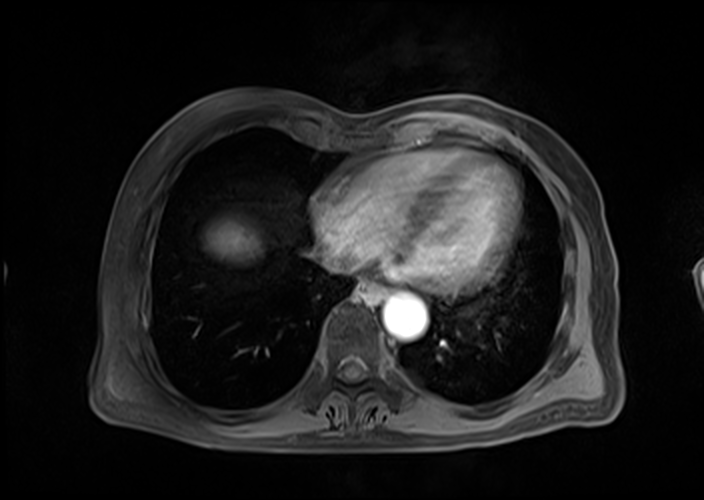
Gd-EOB-DTPA MRI, hepatobiliary phase, before liver resection, axial image.
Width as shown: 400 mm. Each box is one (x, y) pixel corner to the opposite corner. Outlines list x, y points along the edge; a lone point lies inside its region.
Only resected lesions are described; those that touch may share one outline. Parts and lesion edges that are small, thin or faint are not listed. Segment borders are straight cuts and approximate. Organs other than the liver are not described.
Anatomy and findings:
- Segment VIII: outline 214,218 237,218 251,226 263,246 261,255 247,265 230,265 210,255 202,245 202,230
This slice passes through no resected lesion.